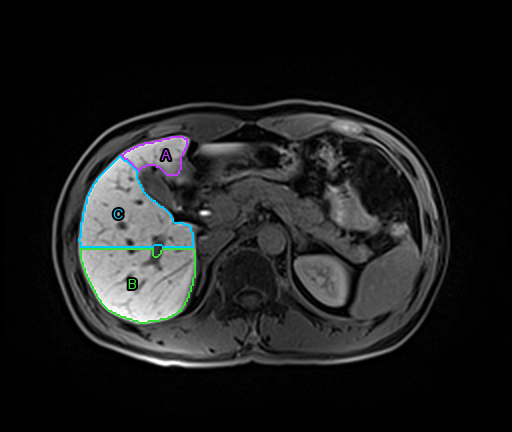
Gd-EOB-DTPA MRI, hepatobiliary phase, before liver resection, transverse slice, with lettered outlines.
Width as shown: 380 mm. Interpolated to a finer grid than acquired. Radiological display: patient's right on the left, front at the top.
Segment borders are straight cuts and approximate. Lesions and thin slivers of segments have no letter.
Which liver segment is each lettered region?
A: Couinaud segment IV
B: Couinaud segment VI
C: Couinaud segment V